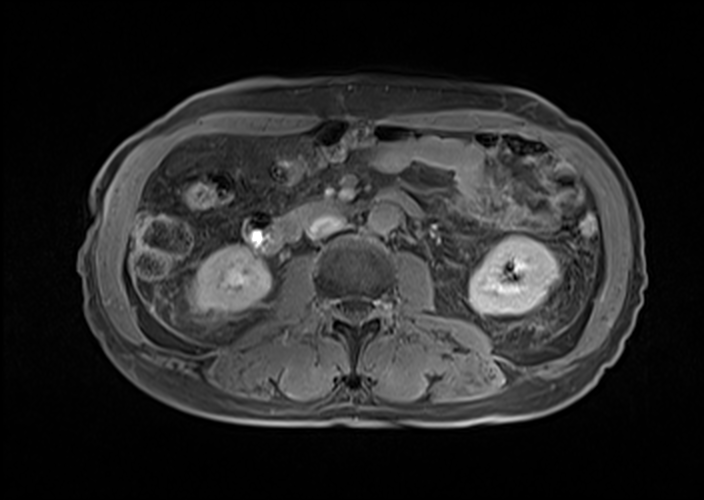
Preoperative liver MRI, hepatobiliary phase (gadoxetate), transverse slice.
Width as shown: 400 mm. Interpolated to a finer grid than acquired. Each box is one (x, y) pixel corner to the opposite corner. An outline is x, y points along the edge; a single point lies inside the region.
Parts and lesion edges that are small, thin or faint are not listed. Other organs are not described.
The right back muscle group (paraspinal) is seen at outline 290,342 309,344 314,348 331,346 345,354 345,371 331,393 317,399 288,399 276,387 271,393 264,393 261,399 250,399 230,393 214,379 216,368 232,358 275,350. The left back muscle group (paraspinal) is seen at outline 388,340 404,344 427,340 451,348 462,358 493,364 503,383 489,395 438,403 432,388 444,382 428,377 425,383 429,389 419,397 382,401 366,375 366,360 374,348.